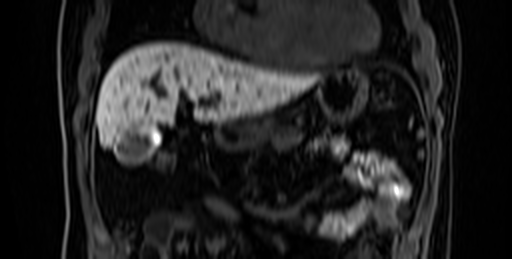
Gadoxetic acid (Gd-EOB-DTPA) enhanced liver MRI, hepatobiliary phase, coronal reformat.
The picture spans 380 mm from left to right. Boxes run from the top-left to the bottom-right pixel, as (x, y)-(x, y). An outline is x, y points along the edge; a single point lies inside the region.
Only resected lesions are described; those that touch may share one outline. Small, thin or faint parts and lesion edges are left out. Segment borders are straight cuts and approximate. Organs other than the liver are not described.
{"segment 2": "(216, 77)", "segment 3": "(227, 108)", "segment 4": "(155, 76)", "segment 5": "(110, 125)", "segment 8": "(112, 99)"}
This slice passes through no resected lesion.